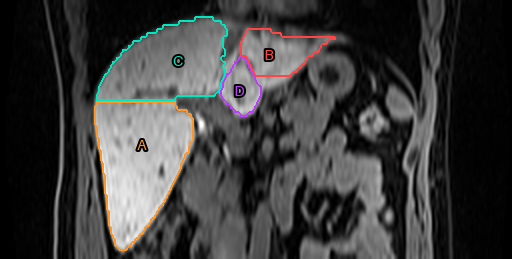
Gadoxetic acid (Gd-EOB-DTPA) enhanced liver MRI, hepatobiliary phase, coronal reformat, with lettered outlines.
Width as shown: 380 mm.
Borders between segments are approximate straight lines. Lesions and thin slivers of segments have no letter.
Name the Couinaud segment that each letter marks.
A: Couinaud segment V
B: Couinaud segment II
C: Couinaud segment VIII
D: Couinaud segment I